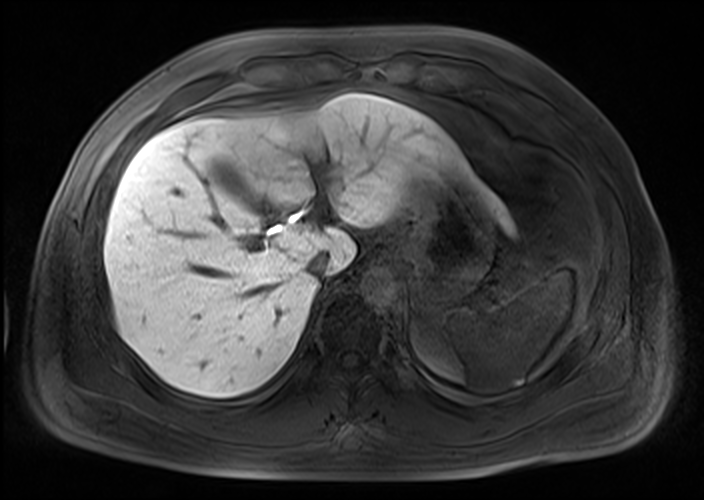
Hepatobiliary-phase MRI of the liver with Gd-EOB-DTPA, transverse slice.
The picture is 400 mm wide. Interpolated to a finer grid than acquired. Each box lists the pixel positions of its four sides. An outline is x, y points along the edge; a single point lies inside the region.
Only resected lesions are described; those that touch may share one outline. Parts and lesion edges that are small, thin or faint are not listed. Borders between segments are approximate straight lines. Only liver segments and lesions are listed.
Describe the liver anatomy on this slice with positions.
Segment I is seen at left=308, top=226, right=357, bottom=275. Segment III occupies outline (344, 92) (389, 98) (437, 122) (461, 148) (473, 173) (499, 196) (517, 226) (517, 241) (496, 223) (477, 193) (451, 177) (422, 177) (379, 227) (358, 229) (346, 223) (330, 205) (330, 160) (324, 157) (314, 115). Segment IV occupies outline (306, 110) (315, 110) (325, 158) (323, 165) (311, 172) (315, 193) (303, 212) (315, 228) (309, 233) (268, 217) (268, 210) (223, 159) (213, 162) (213, 177) (243, 205) (136, 155) (150, 136) (180, 122) (261, 118). Segment VII is seen at outline (306, 270) (319, 280) (319, 285) (303, 331) (285, 365) (267, 383) (247, 393) (210, 397) (174, 387) (154, 373) (118, 331) (123, 334). Segment VIII is seen at outline (134, 154) (300, 234) (305, 232) (311, 249) (317, 253) (305, 271) (122, 333) (116, 323) (114, 300) (104, 269) (104, 234) (114, 190).